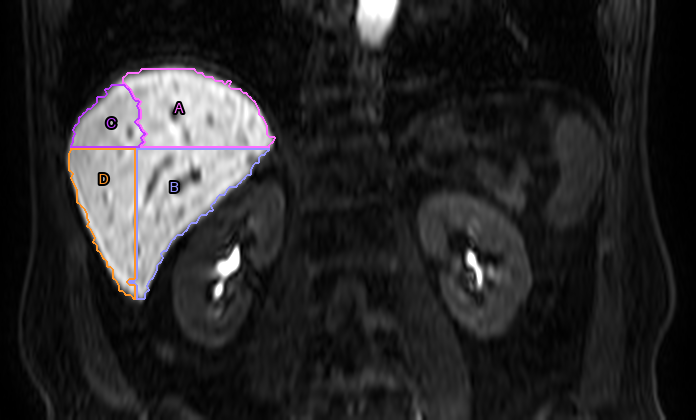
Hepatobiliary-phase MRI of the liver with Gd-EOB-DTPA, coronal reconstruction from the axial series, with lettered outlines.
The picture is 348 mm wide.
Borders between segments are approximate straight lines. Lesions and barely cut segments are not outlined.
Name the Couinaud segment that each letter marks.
A: S7
B: S6
C: S8
D: S5